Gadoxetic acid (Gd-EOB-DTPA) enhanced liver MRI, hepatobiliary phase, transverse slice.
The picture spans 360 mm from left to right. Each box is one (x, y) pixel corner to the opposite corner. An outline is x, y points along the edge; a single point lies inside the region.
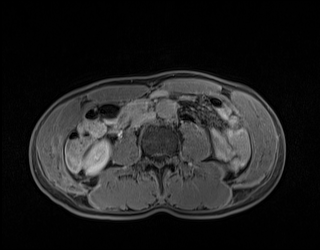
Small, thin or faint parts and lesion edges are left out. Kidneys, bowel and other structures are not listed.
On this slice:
- Right paraspinal muscle group: (91, 177) to (157, 209)
- Left paraspinal muscle group: (167, 176) to (228, 207)